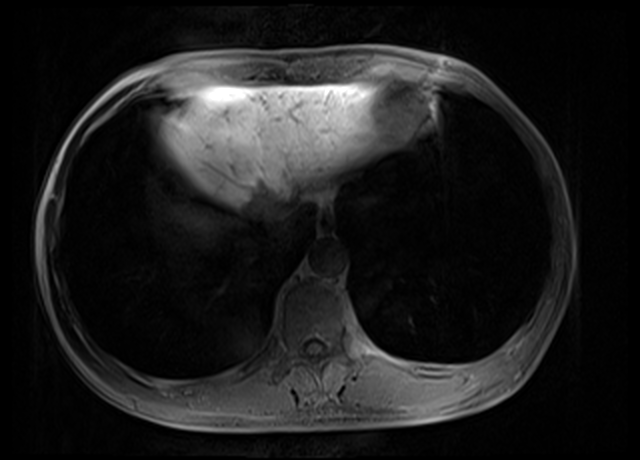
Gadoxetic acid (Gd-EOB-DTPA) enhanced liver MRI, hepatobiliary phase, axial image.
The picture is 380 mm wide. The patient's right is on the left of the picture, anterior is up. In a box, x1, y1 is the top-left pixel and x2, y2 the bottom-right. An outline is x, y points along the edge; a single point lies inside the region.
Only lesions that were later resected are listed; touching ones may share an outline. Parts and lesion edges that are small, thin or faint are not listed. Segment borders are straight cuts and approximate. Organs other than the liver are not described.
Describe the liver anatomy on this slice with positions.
Segment II (left lateral section, superior): (305, 131). Segment IV (left medial section) lies at (221, 127). Segment VIII (right anterior section, superior) lies at (206, 179).
No lesion that was later resected is cut by this slice.